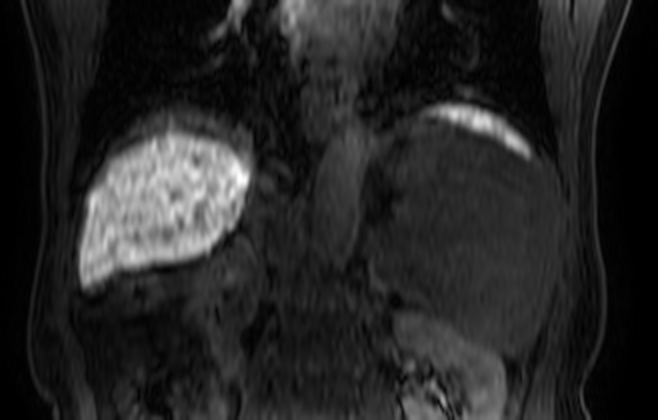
Liver MRI in the hepatobiliary phase after gadoxetic acid, coronal reformat.
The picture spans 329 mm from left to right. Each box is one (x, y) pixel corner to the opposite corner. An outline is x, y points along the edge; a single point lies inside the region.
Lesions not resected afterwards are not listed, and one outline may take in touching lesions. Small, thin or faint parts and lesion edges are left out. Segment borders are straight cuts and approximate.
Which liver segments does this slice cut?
Segments 2, 6 and 7.
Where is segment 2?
Outline 441,100 464,100 469,108 490,108 498,112 515,128 521,129 523,138 529,141 529,154 517,155 512,147 505,147 496,135 473,131 470,123 453,123 440,115 424,114 438,108.
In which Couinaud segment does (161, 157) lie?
Segment 7.
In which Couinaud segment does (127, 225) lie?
Segment 6.